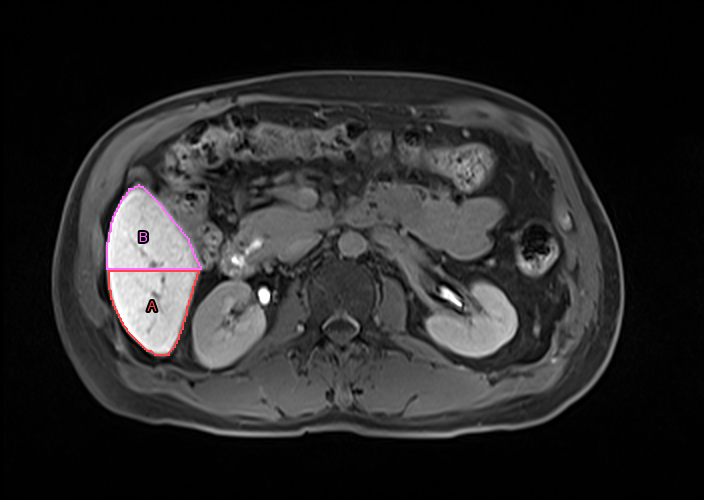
Hepatobiliary-phase MRI of the liver with Gd-EOB-DTPA, transverse slice, with regions outlined and lettered.
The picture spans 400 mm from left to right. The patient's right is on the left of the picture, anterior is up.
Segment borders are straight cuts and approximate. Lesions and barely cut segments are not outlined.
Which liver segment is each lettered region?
A: segment VI
B: segment V